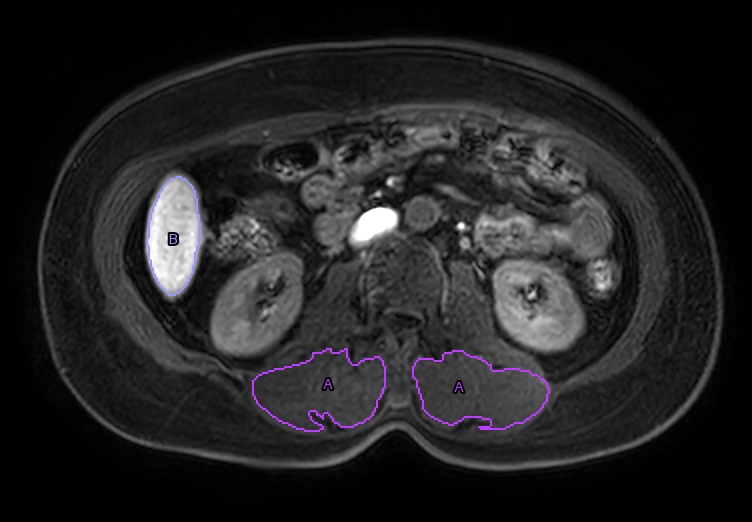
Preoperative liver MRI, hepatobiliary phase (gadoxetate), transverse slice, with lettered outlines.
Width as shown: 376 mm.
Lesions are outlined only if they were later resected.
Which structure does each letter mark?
A: back muscle group (paraspinal)
B: liver